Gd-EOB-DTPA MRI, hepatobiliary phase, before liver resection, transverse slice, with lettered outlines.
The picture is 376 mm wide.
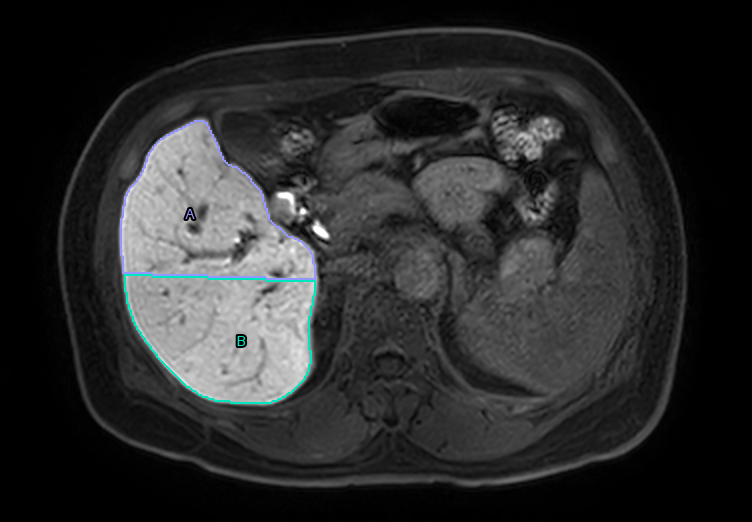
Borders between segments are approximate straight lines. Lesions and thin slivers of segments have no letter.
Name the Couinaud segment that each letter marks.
A: segment 5
B: segment 6